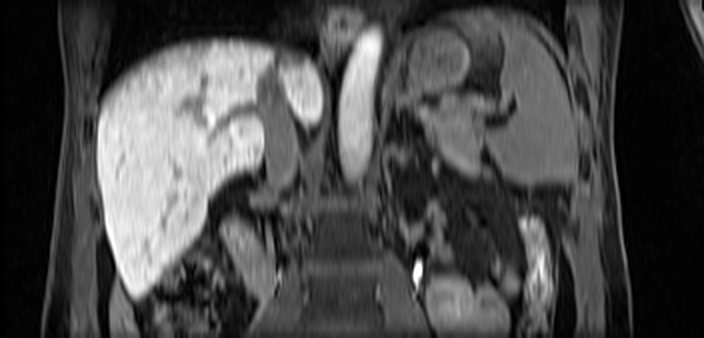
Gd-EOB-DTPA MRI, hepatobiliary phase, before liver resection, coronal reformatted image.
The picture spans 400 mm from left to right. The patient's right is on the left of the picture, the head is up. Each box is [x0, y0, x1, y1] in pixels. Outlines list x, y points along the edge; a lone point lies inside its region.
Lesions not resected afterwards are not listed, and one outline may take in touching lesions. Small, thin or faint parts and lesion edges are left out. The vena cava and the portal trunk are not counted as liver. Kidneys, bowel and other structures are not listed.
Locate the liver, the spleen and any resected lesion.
The liver occupies outline 174,48 273,48 249,112 259,117 263,128 263,157 260,163 243,163 233,170 231,178 207,202 205,230 193,246 167,265 153,289 133,300 108,241 98,178 98,122 116,93 114,85 120,85 131,69 161,53 172,53 and outline 295,63 312,63 321,80 323,104 316,126 305,126 298,120 284,93 278,70 292,69. The spleen is seen at outline 507,26 524,26 555,64 573,154 564,179 517,179 514,173 504,172 498,154 490,151 488,138 500,135 516,109 504,77.